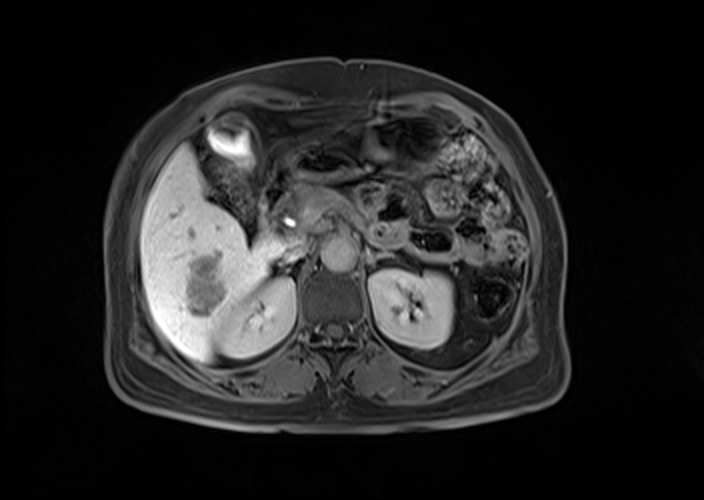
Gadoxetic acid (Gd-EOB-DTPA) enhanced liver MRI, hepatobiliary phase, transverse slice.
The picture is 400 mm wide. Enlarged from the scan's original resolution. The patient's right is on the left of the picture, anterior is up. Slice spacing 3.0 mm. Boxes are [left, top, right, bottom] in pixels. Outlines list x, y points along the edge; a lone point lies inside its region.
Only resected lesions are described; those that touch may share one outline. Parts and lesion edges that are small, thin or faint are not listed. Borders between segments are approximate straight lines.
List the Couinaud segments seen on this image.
S5 and S6.
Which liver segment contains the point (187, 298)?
S6.